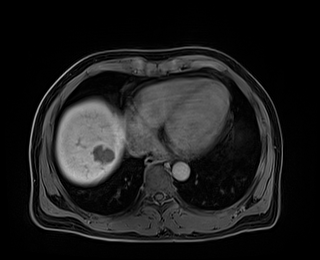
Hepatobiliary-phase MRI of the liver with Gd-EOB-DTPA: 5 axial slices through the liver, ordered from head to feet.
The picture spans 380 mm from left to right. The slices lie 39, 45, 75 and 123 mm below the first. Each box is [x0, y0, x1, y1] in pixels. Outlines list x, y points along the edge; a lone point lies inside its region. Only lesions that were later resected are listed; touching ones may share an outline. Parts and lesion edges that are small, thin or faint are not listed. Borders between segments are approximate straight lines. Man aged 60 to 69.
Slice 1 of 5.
Shows S4, S7 and S8. Focal liver lesion at [90, 144, 115, 166], lying in S8, partly also S7, measuring 31 mm on this slice, hypointense relative to the liver.
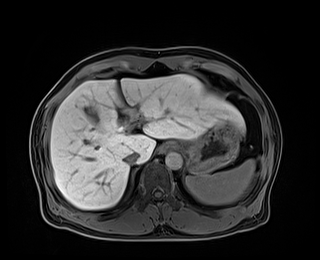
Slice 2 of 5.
Shows S1, S2, S4, S7 and S8.
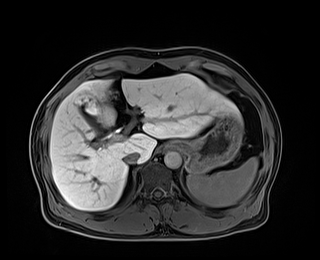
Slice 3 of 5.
Shows S1, S3, S4, S7 and S8.
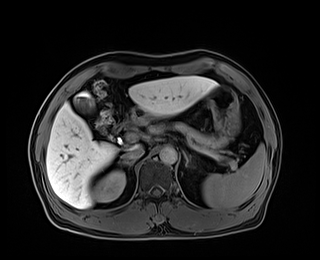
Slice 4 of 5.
Shows S3, S5 and S6.
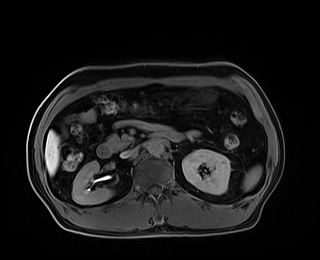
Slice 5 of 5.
Shows the liver.
Overall: focal liver lesion in S8, up to 31 mm across; later resected. Histology of the resected specimen: hepatocellular carcinoma. Pathology of the surrounding liver: fibrosis or cirrhosis.